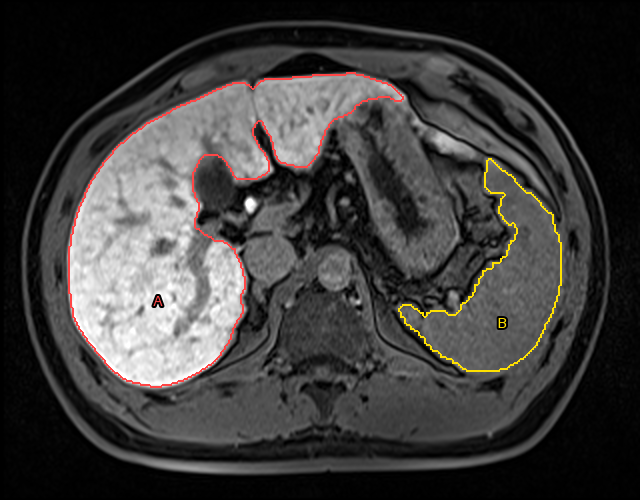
Hepatobiliary-phase MRI of the liver with Gd-EOB-DTPA, transverse slice, with regions outlined and lettered.
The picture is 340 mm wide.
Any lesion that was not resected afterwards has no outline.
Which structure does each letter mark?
A: liver
B: spleen